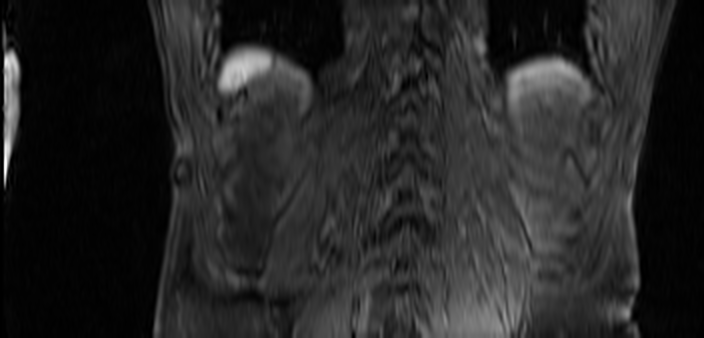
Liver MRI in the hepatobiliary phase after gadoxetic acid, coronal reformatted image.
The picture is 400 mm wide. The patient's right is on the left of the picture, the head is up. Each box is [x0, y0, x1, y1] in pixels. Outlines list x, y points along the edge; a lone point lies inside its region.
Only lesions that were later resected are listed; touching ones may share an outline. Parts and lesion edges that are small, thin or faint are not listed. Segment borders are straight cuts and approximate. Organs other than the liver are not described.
{"segment VII (right posterior section, superior)": "outline 231,53 262,53 267,61 261,72 255,73 247,83 237,83 234,89 219,89 220,64"}
No resected lesion lies on this slice.